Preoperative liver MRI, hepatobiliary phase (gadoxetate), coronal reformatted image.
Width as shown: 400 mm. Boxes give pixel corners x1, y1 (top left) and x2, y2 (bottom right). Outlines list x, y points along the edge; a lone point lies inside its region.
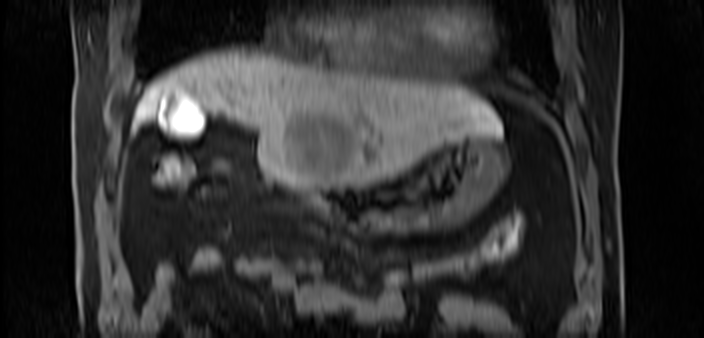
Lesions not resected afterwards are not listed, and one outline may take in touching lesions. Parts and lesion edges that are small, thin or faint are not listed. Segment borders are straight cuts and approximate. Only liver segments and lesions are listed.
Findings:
- Segment 2: (320, 94)
- Segment 3: (307, 152)
- Segment 4: (240, 86)
- Liver lesion: x1=282 y1=111 x2=353 y2=179; lying in segment 3; measuring 43 mm on this slice; hypointense relative to the liver